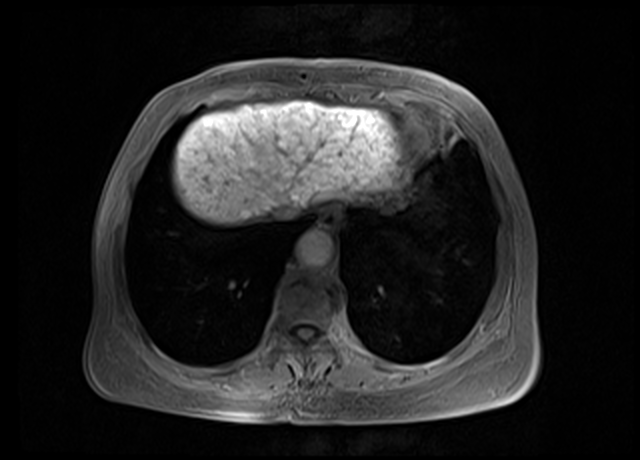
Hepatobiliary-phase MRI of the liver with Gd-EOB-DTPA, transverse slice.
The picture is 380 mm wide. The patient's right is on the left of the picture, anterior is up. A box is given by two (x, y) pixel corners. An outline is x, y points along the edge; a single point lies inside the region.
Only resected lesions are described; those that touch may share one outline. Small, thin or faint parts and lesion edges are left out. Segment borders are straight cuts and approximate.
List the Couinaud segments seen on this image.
Couinaud segments II, IV and VIII.
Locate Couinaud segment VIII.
Outline (178, 154) (193, 158) (232, 186) (269, 207) (237, 221) (216, 221) (196, 215) (184, 205) (178, 193).
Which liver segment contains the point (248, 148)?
Couinaud segment IV.
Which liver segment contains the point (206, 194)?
Couinaud segment VIII.
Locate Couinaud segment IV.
Outline (278, 104) (283, 104) (293, 201) (266, 205) (193, 157) (178, 153) (182, 136) (202, 116) (233, 112) (244, 106).